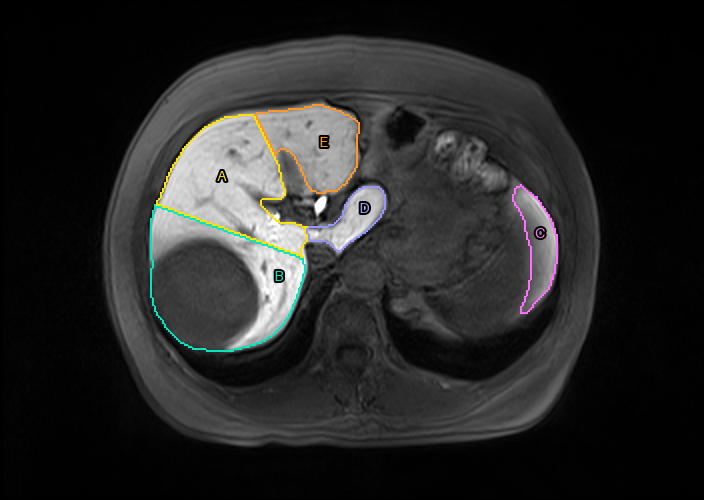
Gd-EOB-DTPA MRI, hepatobiliary phase, before liver resection, transverse slice, with regions outlined and lettered.
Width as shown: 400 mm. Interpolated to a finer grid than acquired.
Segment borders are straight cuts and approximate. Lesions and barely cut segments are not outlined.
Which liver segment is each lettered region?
A: segment 8
B: segment 7
C: segment 3
D: segment 1
E: segment 4